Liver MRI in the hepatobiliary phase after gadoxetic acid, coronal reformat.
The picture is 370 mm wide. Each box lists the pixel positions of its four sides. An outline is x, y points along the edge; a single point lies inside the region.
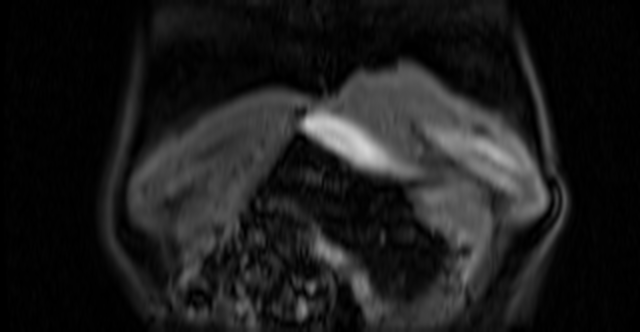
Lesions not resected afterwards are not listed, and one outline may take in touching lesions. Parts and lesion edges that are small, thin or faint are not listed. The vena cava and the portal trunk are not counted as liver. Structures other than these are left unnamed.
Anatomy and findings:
- Liver: outline (313, 109) (322, 109) (333, 119) (344, 119) (347, 125) (353, 125) (353, 128) (370, 140) (383, 156) (383, 164) (357, 165) (349, 155) (341, 155) (338, 149) (332, 149) (330, 144) (317, 139) (306, 128) (304, 117)
No lesion that was later resected is cut by this slice.